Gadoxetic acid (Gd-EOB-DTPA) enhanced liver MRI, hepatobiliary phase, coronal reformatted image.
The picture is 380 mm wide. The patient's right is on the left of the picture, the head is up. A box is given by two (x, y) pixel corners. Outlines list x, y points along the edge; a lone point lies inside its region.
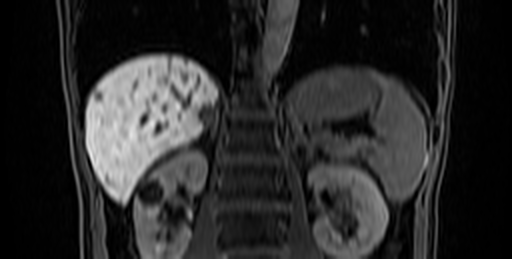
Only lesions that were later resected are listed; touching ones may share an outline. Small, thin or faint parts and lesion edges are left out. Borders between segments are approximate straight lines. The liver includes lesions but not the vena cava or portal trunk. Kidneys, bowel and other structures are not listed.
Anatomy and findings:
- Liver: (86, 53)-(215, 205)
- Spleen: (372, 77)-(427, 197)
No resected lesion lies on this slice.